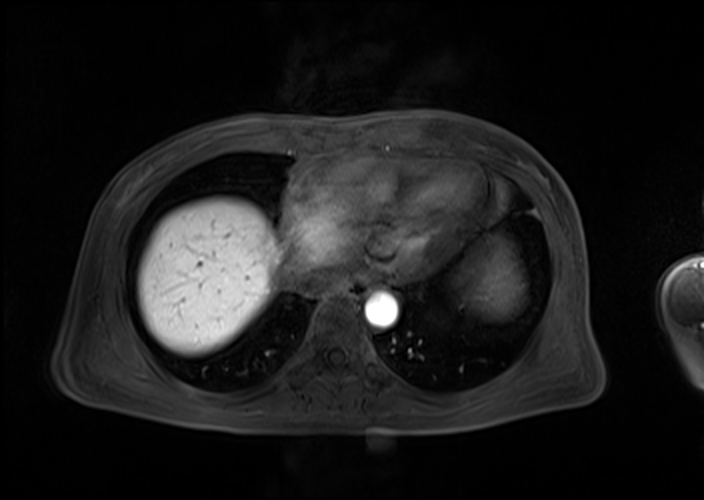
Gd-EOB-DTPA MRI, hepatobiliary phase, before liver resection, transverse slice.
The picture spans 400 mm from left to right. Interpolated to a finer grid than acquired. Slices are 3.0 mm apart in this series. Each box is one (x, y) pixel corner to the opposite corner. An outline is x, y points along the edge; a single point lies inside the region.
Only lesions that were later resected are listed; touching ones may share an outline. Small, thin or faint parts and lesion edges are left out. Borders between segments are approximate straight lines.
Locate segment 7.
Outline 266,290 265,301 259,313 235,337 219,349 201,357 182,357 168,351 150,335 144,325 188,312 207,310 216,304.
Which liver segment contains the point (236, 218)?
Segment 4.
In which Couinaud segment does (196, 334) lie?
Segment 7.
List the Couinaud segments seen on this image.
Segments 4, 7 and 8.
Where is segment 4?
Outline 210,200 237,202 251,208 265,222 273,249 268,251 184,209 184,206.